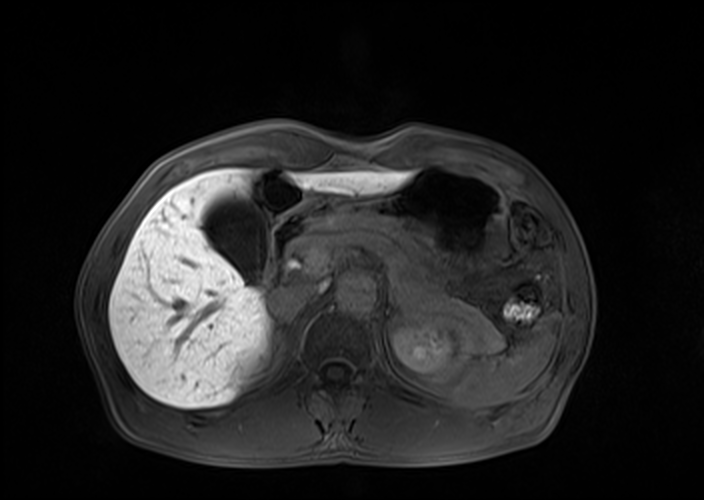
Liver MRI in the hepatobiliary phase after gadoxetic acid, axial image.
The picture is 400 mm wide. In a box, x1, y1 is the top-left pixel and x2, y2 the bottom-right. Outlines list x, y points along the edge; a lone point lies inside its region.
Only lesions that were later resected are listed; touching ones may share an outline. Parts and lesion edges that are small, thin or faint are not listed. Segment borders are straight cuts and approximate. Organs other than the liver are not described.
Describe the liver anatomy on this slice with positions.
Couinaud segment III is seen at (340, 182). Couinaud segment IV lies at (208, 187). Couinaud segment V is seen at (169, 260). Couinaud segment VI: (188, 355).